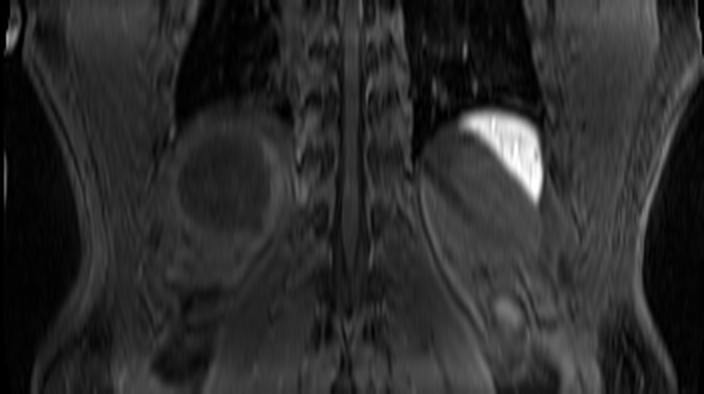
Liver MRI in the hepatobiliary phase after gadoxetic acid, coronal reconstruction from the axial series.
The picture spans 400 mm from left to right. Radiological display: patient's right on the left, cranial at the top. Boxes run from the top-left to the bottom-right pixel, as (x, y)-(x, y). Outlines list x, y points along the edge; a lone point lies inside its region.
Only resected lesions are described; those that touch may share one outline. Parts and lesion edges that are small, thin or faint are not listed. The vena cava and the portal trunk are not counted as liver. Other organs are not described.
The liver occupies outline (193, 117) (260, 117) (259, 127) (285, 155) (281, 213) (275, 232) (253, 247) (254, 258) (183, 264) (176, 257) (186, 250) (188, 235) (174, 220) (166, 192) (170, 167) (176, 164) (172, 155) (180, 146) (176, 136) (186, 133) and outline (469, 111) (508, 111) (511, 117) (533, 118) (533, 127) (541, 136) (539, 152) (543, 155) (543, 189) (538, 208) (504, 170) (498, 155) (480, 140) (478, 134) (462, 127) (462, 118). The spleen occupies outline (439, 142) (480, 142) (481, 152) (495, 161) (503, 177) (511, 185) (521, 186) (521, 195) (535, 210) (536, 251) (525, 251) (512, 233) (505, 233) (492, 221) (480, 220) (458, 195) (458, 186) (444, 177) (450, 161) (440, 152). Focal liver lesion: outline (193, 117) (260, 117) (245, 127) (285, 155) (287, 189) (273, 198) (281, 204) (275, 232) (232, 258) (215, 258) (199, 245) (174, 201) (170, 167) (186, 152) (180, 143) (212, 140) (212, 124), longest diameter 84 mm here.